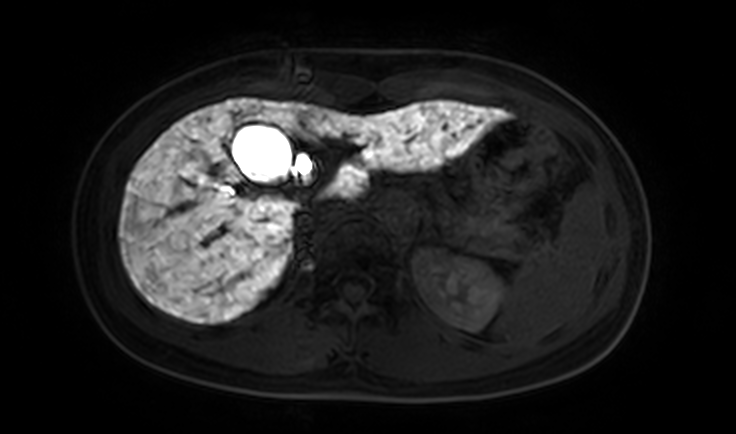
Liver MRI in the hepatobiliary phase after gadoxetic acid, transverse slice.
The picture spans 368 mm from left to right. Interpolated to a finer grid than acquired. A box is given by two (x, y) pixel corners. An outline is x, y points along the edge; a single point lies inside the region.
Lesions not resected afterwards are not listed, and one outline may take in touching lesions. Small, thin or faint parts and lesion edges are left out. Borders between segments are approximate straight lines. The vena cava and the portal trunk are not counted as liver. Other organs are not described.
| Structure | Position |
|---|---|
| liver | outline (238, 100) (356, 118) (420, 102) (465, 102) (509, 119) (484, 129) (471, 149) (441, 169) (413, 173) (370, 165) (357, 141) (318, 133) (305, 117) (287, 131) (263, 121) (234, 127) (225, 146) (239, 174) (231, 193) (293, 202) (291, 251) (251, 309) (223, 325) (194, 325) (150, 307) (136, 293) (124, 273) (118, 220) (142, 156) (188, 116) and box (332, 164)-(365, 193) |
| spleen | outline (584, 186) (595, 192) (603, 218) (601, 247) (597, 248) (589, 295) (541, 335) (514, 341) (506, 325) (506, 310) (514, 286) (548, 254) (554, 253) (574, 192) |
This slice passes through no resected lesion.